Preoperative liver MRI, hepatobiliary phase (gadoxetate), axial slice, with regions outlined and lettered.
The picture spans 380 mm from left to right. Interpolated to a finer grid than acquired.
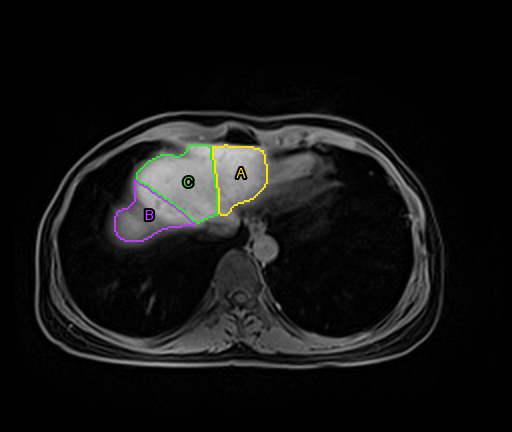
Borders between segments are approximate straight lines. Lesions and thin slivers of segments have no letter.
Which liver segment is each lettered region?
A: Couinaud segment II
B: Couinaud segment VIII
C: Couinaud segment IV